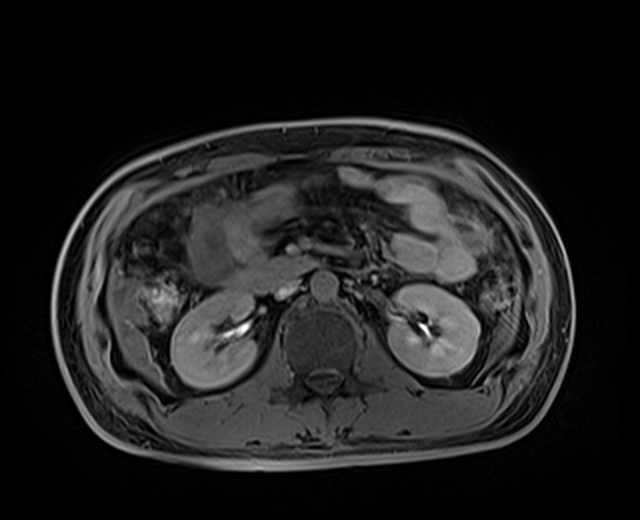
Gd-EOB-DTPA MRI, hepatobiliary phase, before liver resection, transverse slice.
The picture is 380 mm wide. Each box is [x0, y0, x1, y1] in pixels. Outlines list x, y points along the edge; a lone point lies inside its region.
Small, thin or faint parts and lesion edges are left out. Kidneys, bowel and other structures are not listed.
Right paraspinal musculature: outline 242,398 261,400 268,408 287,406 288,412 315,404 321,412 321,427 315,428 319,437 306,431 297,443 254,439 241,447 206,447 178,437 164,421 182,406. The left paraspinal musculature lies at outline 394,392 412,396 483,394 495,396 499,405 493,417 483,425 437,437 360,435 357,439 350,439 348,434 352,428 349,425 343,429 334,425 334,410 342,402 367,402.